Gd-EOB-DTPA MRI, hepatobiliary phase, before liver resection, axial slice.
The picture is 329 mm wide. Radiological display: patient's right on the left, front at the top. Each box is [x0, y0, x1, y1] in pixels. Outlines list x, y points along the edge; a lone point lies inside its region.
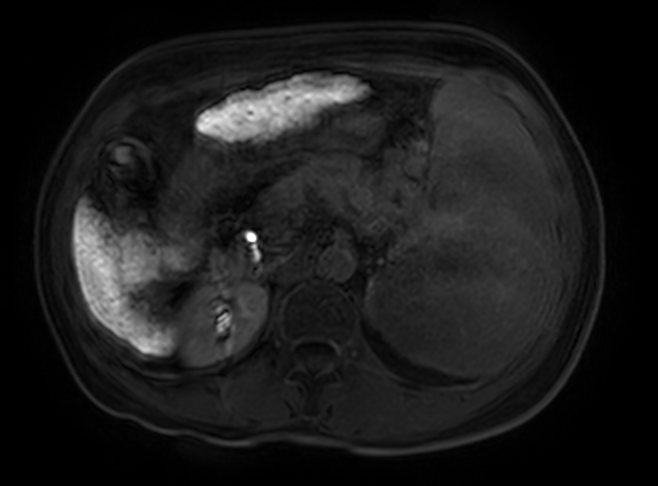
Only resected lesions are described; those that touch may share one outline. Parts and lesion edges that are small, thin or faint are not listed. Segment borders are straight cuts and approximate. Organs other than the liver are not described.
Couinaud segment III occupies outline 296,74 355,78 373,93 360,95 355,103 332,103 305,125 241,143 202,135 194,129 198,116 208,106 223,102 226,96 248,90 261,92 268,84 287,82. Couinaud segment V: outline 84,198 106,228 122,234 139,234 160,248 181,248 191,252 195,261 78,281 72,265 72,236. Couinaud segment VI lies at outline 186,262 197,262 199,267 195,271 178,271 171,275 146,275 133,286 129,296 130,306 143,310 171,334 175,355 148,353 112,333 96,317 78,285 80,280 95,280.
This slice passes through no resected lesion.